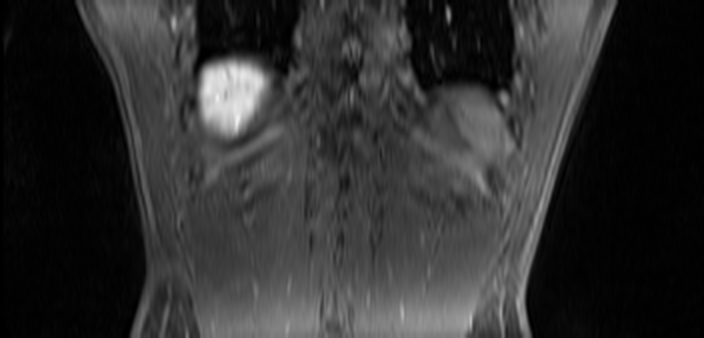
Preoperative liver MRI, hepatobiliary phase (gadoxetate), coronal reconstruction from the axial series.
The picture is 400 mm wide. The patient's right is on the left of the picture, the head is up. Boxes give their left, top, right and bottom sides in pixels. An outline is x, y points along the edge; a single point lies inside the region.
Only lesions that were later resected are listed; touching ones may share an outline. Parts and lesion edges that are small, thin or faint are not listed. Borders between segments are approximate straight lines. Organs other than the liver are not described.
S7 lies at (229, 92).
No lesion that was later resected is cut by this slice.